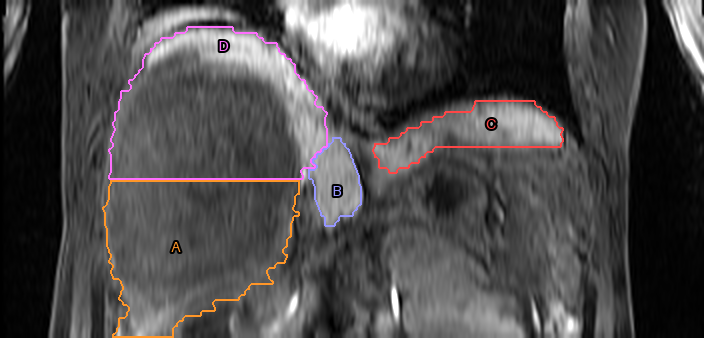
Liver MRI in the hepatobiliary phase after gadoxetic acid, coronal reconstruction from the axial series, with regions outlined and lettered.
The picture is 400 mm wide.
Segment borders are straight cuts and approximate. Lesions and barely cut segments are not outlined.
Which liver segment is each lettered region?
A: S5
B: S1
C: S2
D: S8